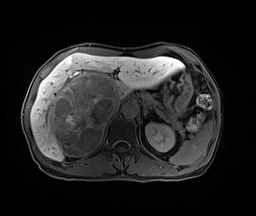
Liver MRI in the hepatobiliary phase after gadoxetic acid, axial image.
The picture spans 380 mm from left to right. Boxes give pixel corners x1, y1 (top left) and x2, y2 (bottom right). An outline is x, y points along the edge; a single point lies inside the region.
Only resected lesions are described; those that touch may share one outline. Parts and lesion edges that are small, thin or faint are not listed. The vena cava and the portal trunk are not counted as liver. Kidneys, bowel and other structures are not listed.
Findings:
- Liver: outline 76,52 101,56 166,56 177,59 184,67 168,75 154,86 145,89 132,88 125,96 118,100 114,114 106,125 104,136 95,148 82,156 69,156 64,153 59,160 41,152 31,126 31,111 43,81 60,61
- Spleen: outline 210,120 212,121 211,134 205,148 199,156 194,160 184,164 179,164 174,162 170,163 168,160 179,151 184,142 194,139
- Right paraspinal musculature: x1=66 y1=153 x2=119 y2=174
- Left paraspinal musculature: x1=124 y1=155 x2=176 y2=175
- Liver lesion: x1=52 y1=72 x2=118 y2=156; longest diameter 132 mm here; darker than the surrounding parenchyma